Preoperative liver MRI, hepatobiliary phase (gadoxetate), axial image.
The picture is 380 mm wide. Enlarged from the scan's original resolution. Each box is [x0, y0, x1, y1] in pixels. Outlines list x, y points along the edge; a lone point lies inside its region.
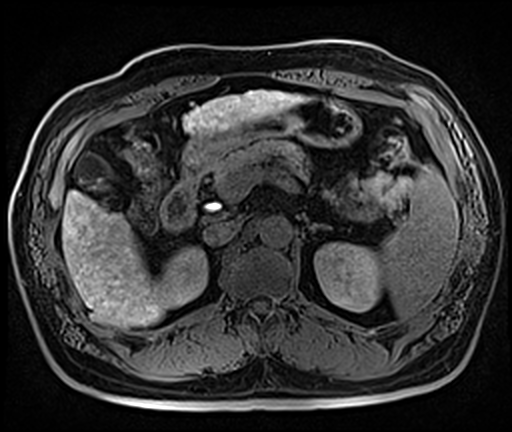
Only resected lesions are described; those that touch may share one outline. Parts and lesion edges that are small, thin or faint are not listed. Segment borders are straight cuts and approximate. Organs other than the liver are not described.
Segment 3 is seen at (221, 113). Segment 5 lies at (93, 240). Segment 6: (122, 296).